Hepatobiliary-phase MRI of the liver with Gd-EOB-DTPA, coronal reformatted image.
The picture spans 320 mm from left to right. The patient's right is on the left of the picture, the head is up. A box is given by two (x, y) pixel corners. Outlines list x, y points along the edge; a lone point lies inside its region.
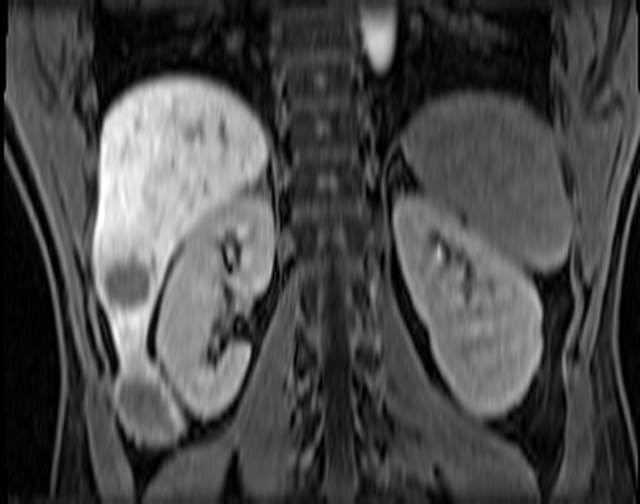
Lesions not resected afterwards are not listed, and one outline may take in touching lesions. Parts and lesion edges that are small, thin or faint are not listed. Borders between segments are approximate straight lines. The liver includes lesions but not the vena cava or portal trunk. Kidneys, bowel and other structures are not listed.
Liver: outline (159, 77) (202, 77) (230, 91) (261, 127) (265, 159) (252, 181) (177, 239) (163, 267) (149, 309) (147, 355) (149, 369) (167, 379) (183, 425) (170, 447) (141, 447) (114, 411) (120, 358) (110, 334) (112, 316) (96, 285) (94, 239) (104, 120) (127, 91) (156, 84). The spleen occupies outline (463, 91) (526, 105) (555, 141) (571, 225) (560, 265) (531, 265) (510, 244) (475, 230) (458, 202) (428, 201) (428, 190) (406, 159) (404, 134) (427, 105) (460, 98). The hepatic lesion lies at outline (151, 259) (157, 260) (159, 271) (147, 306) (137, 307) (134, 314) (113, 314) (108, 302) (102, 299) (100, 274) (107, 266) (148, 266) and outline (123, 364) (148, 364) (151, 378) (167, 379) (161, 390) (177, 421) (177, 439) (170, 447) (141, 447) (138, 440) (130, 439) (128, 428) (120, 425) (122, 414) (115, 412) (114, 407) (124, 376), in segment VI, 48 mm across on this slice (largest piece), hypointense to the surrounding liver.